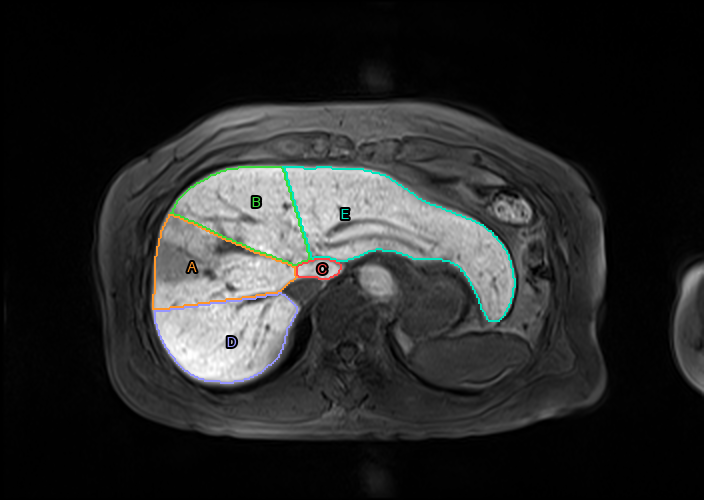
Hepatobiliary-phase MRI of the liver with Gd-EOB-DTPA, axial slice, with regions outlined and lettered.
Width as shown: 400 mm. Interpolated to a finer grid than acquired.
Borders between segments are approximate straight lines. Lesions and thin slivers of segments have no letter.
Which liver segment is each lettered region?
A: Couinaud segment VIII
B: Couinaud segment IV
C: Couinaud segment I
D: Couinaud segment VII
E: Couinaud segment II